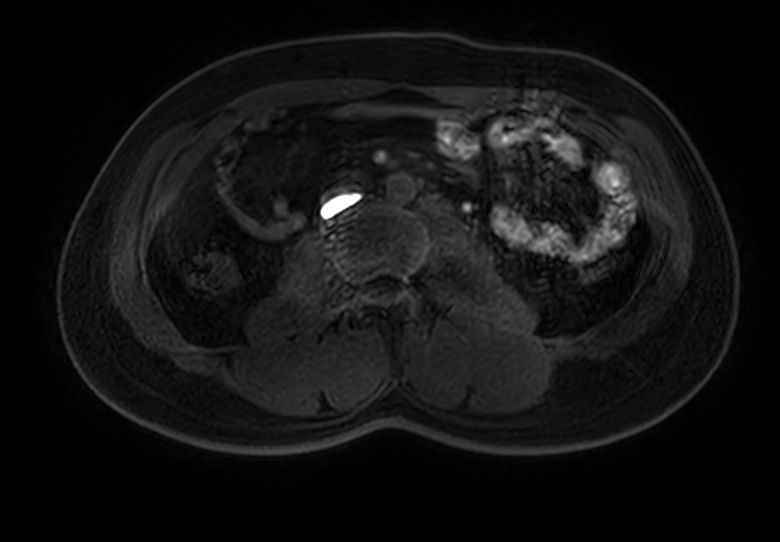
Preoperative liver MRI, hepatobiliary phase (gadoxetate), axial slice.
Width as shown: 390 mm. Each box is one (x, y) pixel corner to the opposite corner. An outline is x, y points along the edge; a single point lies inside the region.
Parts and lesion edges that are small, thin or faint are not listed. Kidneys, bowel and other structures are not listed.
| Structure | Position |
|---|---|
| right paraspinal musculature | (238, 316) to (387, 411) |
| left paraspinal musculature | (404, 320) to (549, 411) |